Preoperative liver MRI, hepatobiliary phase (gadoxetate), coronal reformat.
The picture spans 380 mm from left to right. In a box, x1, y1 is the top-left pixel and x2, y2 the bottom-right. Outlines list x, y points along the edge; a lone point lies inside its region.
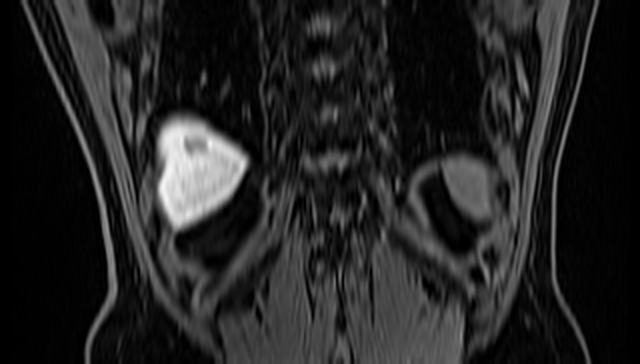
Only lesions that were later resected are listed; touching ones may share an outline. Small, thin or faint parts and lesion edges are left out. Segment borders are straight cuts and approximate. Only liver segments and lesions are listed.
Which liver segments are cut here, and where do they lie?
Segment VI: outline 165,172 241,172 241,175 226,201 221,201 205,216 199,216 197,221 174,226 160,195 160,183. Segment VII lies at outline 175,121 192,121 194,126 204,126 213,137 221,137 223,142 229,142 243,158 243,170 166,171 162,132 167,126 173,126.
This slice passes through no resected lesion.